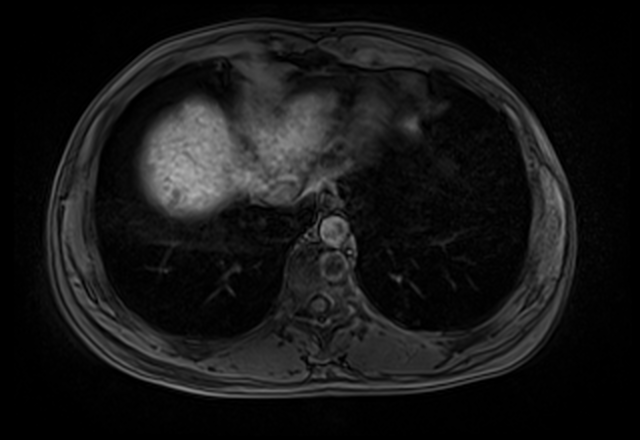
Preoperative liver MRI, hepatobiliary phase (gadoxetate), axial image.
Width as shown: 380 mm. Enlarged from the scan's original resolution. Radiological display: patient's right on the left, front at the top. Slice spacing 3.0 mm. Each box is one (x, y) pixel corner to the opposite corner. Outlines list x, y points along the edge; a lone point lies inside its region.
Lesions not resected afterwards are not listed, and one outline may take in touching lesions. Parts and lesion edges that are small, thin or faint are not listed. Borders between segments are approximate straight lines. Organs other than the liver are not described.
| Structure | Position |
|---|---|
| segment 4 | outline 202,104 211,104 219,108 228,118 235,118 248,108 270,114 287,112 291,146 289,163 283,169 263,171 256,171 246,165 238,150 218,129 |
| segment 7 | outline 152,192 179,192 180,194 201,196 202,198 221,201 219,205 207,211 176,213 175,211 170,211 163,203 160,203 152,195 |
| segment 8 | outline 188,102 199,102 203,106 217,129 237,150 253,178 251,185 242,187 227,199 179,191 150,191 144,181 142,156 150,132 168,114 |